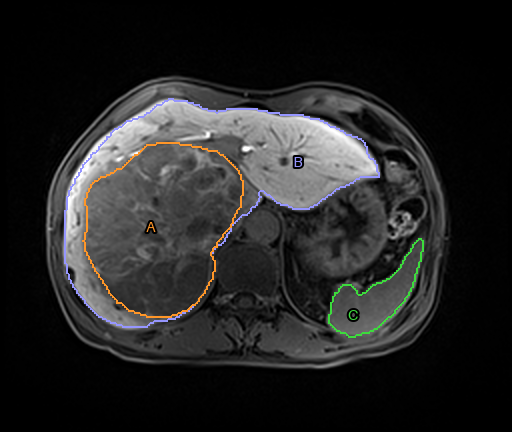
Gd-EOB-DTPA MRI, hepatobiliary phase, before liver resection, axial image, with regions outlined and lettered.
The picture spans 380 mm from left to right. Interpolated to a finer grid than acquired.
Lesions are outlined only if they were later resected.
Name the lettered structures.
A: focal liver lesion (later resected)
B: liver
C: spleen